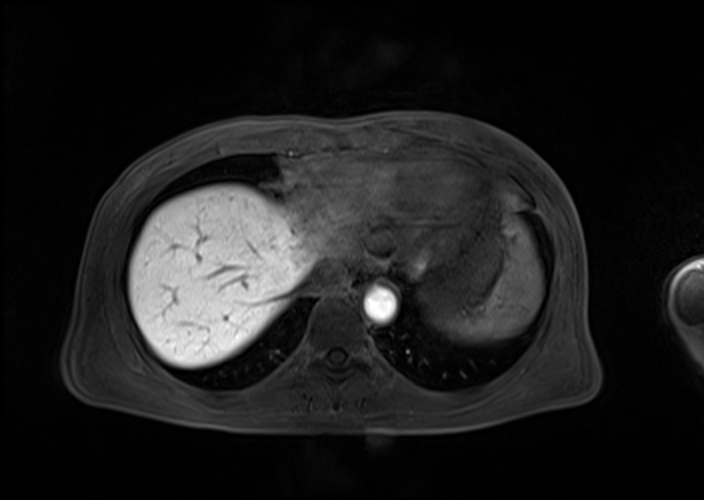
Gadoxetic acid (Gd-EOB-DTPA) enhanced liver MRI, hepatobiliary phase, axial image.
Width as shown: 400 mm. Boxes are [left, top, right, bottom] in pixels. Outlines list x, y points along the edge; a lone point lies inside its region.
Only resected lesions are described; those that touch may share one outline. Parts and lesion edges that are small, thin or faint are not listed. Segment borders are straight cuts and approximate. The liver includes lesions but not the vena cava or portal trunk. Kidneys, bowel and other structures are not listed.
The liver lies at [128, 186, 303, 369].